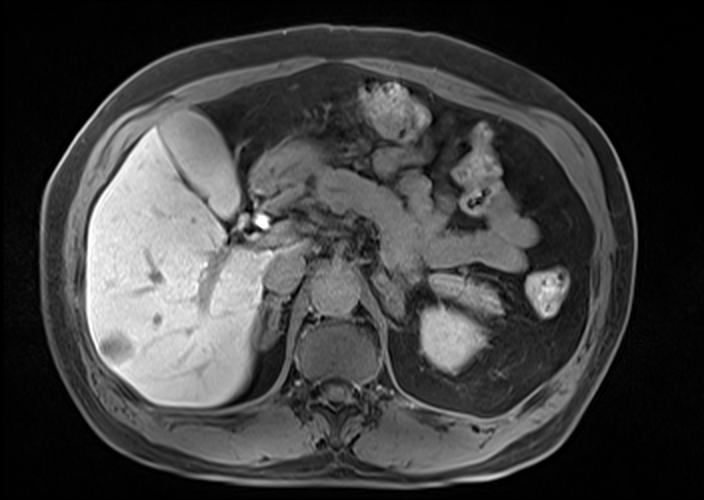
Preoperative liver MRI, hepatobiliary phase (gadoxetate), axial slice.
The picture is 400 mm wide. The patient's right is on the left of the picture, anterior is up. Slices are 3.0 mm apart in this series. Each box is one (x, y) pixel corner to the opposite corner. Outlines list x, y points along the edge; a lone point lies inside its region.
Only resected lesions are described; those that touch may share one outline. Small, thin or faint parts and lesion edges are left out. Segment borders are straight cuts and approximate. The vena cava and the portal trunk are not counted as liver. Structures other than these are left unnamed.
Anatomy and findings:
- Liver: (86, 130) to (269, 405)
- Right paraspinal muscle group (erector spinae): (174, 408) to (329, 461)
- Left paraspinal muscle group (erector spinae): (342, 402) to (487, 469)
- Lesion: (98, 330) to (135, 365); located in segment VI; longest diameter 22 mm here; hypointense to the surrounding liver